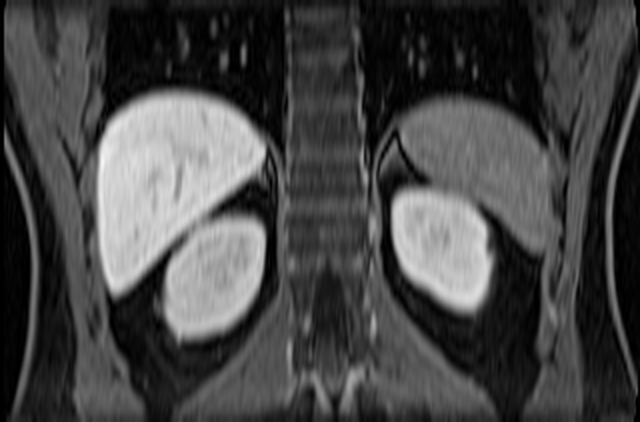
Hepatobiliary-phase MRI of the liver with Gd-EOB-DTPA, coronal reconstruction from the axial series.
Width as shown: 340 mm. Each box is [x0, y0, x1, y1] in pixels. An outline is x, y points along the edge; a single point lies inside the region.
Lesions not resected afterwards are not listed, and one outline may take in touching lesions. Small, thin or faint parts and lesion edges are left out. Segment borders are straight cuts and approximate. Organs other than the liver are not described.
Segment 6 occupies outline 98,191 226,191 227,196 213,203 194,223 187,223 184,230 179,230 134,283 128,289 119,289 115,296 102,262. Segment 7: [98, 92, 263, 191].